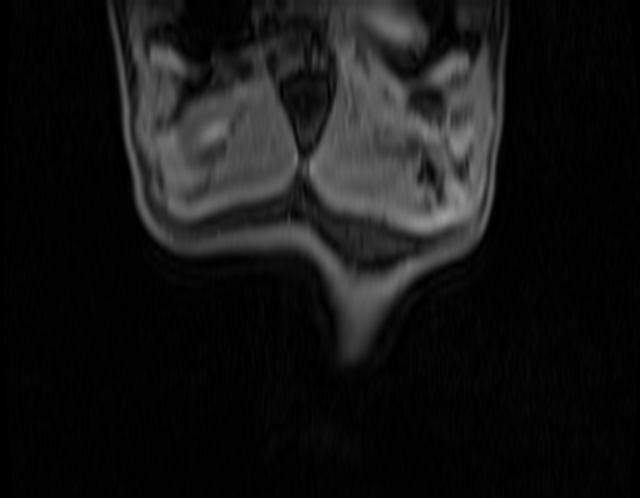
Gadoxetic acid (Gd-EOB-DTPA) enhanced liver MRI, hepatobiliary phase, coronal reformatted image.
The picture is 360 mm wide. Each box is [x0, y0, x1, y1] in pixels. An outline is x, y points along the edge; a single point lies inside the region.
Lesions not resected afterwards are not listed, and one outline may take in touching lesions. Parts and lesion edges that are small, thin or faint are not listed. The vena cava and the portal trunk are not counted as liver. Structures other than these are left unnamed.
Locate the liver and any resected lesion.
The liver is seen at (218, 125).
This slice passes through no resected lesion.